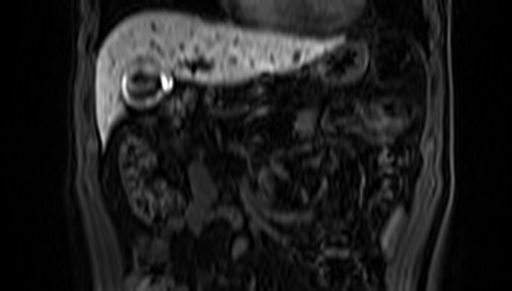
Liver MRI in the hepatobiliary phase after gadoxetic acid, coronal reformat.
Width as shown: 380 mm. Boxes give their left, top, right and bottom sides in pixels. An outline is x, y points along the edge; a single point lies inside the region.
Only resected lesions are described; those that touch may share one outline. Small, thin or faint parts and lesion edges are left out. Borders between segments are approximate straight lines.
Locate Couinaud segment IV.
Outline (155, 8) (184, 12) (205, 21) (203, 47) (198, 56) (187, 61) (188, 76) (163, 72) (161, 68) (145, 68) (143, 64) (126, 64) (122, 68) (126, 43) (122, 33) (126, 20).
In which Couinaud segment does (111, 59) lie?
Couinaud segment VIII.
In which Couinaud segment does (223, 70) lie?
Couinaud segment III.
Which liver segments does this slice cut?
Couinaud segments II, III, IV, V and VIII.